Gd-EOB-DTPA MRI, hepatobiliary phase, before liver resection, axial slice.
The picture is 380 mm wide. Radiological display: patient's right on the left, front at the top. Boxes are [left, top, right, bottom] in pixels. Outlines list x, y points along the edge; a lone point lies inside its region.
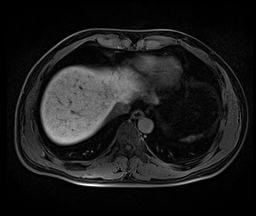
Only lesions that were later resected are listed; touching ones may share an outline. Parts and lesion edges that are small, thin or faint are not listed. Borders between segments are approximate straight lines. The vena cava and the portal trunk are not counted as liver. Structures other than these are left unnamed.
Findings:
- Liver: outline 71,66 82,66 98,71 102,69 107,69 111,71 115,71 118,69 130,70 137,75 142,84 142,90 128,102 117,101 103,119 100,126 90,135 75,142 59,143 53,140 48,135 43,125 41,117 41,104 45,90 53,77 61,70
No resected lesion lies on this slice.